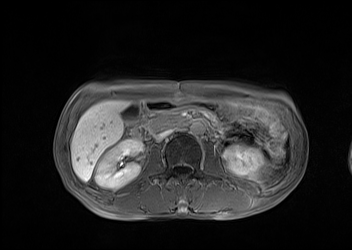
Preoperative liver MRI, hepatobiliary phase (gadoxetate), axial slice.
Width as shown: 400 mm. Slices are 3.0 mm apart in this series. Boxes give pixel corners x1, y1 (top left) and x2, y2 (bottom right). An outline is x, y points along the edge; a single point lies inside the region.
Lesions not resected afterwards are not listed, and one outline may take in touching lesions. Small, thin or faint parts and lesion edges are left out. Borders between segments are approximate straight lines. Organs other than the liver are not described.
Couinaud segment V occupies outline 109,100 122,100 126,106 118,114 123,122 122,136 118,138 112,146 106,148 102,153 72,160 71,138 73,137 73,132 76,128 79,118 94,104 100,101. Couinaud segment VI occupies outline 99,154 101,154 91,172 90,178 87,181 81,180 73,170 72,161.
No resected lesion lies on this slice.